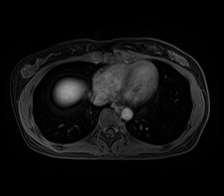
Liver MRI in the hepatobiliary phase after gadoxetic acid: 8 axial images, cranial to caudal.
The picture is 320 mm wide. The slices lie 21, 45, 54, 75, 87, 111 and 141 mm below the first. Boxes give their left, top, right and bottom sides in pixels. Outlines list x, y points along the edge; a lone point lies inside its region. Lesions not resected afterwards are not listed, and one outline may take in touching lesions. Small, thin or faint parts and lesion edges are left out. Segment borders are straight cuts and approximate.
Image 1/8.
Seen here: segment VIII.
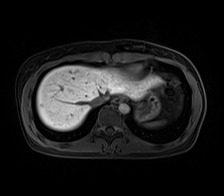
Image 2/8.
Seen here: segments II, IV, VII and VIII.
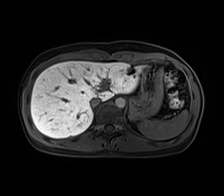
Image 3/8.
Seen here: segments I, II, IV, VII and VIII.
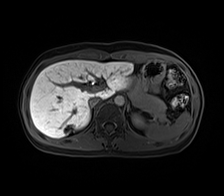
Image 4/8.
Seen here: segments I, III, IV, V and VI. Lesion at left=63, top=124, right=75, bottom=134, in segment VI, longest diameter 22 mm here, darker than the surrounding parenchyma.
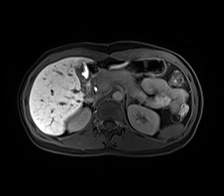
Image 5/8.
Seen here: segments III, V and VI.
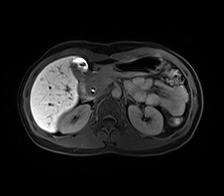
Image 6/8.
Seen here: segments V and VI.
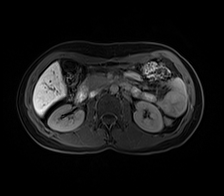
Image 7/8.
Seen here: the liver.
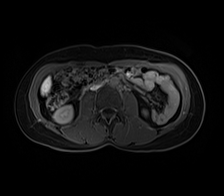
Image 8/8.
Seen here: the liver.
Impression: lesion in segment VI, partly also segment VII, up to 22 mm across; later resected.